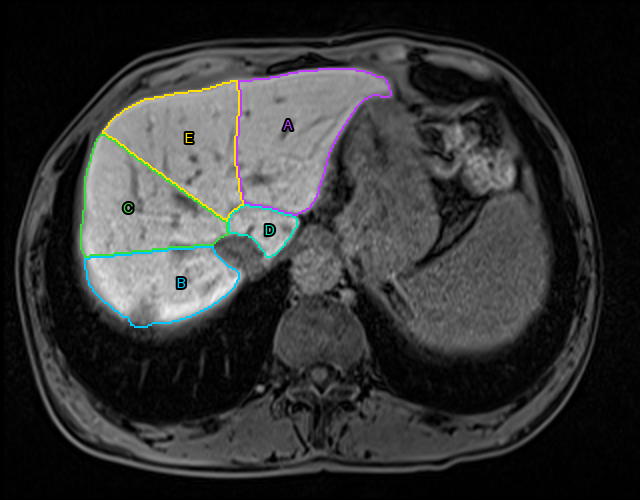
Hepatobiliary-phase MRI of the liver with Gd-EOB-DTPA, transverse slice, with regions outlined and lettered.
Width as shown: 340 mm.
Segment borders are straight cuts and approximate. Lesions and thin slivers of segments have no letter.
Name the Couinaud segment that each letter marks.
A: segment II
B: segment VII
C: segment VIII
D: segment I
E: segment IV